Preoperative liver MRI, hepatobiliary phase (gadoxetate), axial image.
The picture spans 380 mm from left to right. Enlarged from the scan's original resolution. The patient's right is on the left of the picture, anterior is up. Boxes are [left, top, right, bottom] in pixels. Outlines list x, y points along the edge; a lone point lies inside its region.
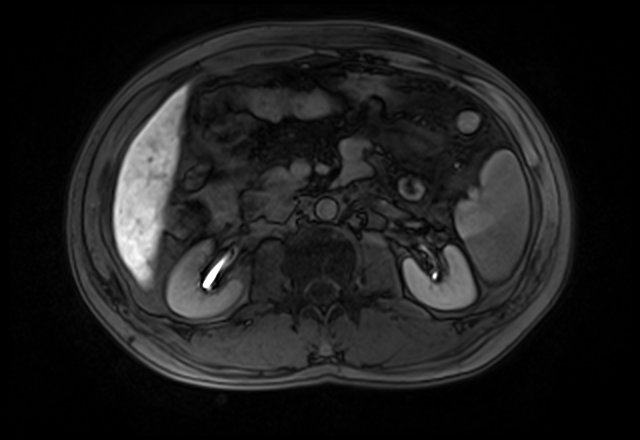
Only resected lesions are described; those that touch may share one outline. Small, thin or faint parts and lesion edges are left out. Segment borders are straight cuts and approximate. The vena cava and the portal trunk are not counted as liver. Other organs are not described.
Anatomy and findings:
- Liver: outline 178,90 183,90 183,109 177,126 177,157 159,210 159,231 149,260 151,273 149,279 142,283 118,249 114,229 116,190 130,146 150,118
- Spleen: outline 500,150 513,154 523,174 527,192 527,235 511,273 499,281 488,281 482,277 470,250 456,231 456,206 462,200 482,199 480,168
- Right paraspinal muscle group: outline 280,316 293,320 296,332 308,320 317,322 319,347 307,358 307,367 240,369 214,361 192,347 192,338 198,330 253,326 256,320
- Left paraspinal muscle group: outline 364,310 404,320 445,322 455,330 455,339 445,351 411,363 356,365 340,355 334,328 344,318 357,326